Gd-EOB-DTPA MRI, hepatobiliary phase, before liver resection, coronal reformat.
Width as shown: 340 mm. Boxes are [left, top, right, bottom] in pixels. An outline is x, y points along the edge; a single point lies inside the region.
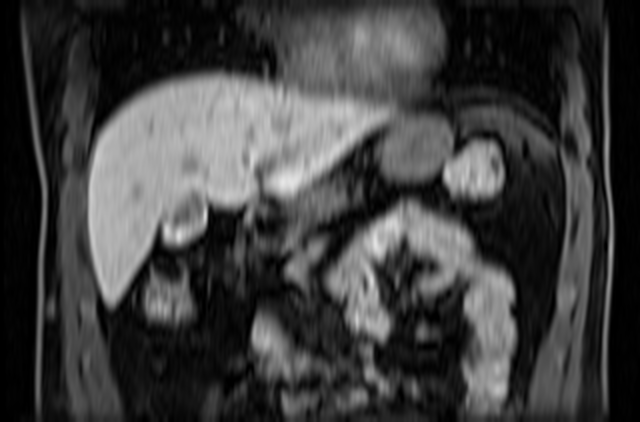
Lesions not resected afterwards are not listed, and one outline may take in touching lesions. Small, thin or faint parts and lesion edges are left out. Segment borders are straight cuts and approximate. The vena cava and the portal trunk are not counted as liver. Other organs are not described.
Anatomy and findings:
- Liver: outline 199,73 254,79 257,86 296,92 299,99 362,99 365,106 390,106 391,117 373,124 326,170 294,190 270,189 278,159 265,157 253,166 257,189 242,203 213,203 210,197 173,203 157,219 149,248 117,301 105,302 88,229 88,186 100,133 141,92
This slice passes through no resected lesion.